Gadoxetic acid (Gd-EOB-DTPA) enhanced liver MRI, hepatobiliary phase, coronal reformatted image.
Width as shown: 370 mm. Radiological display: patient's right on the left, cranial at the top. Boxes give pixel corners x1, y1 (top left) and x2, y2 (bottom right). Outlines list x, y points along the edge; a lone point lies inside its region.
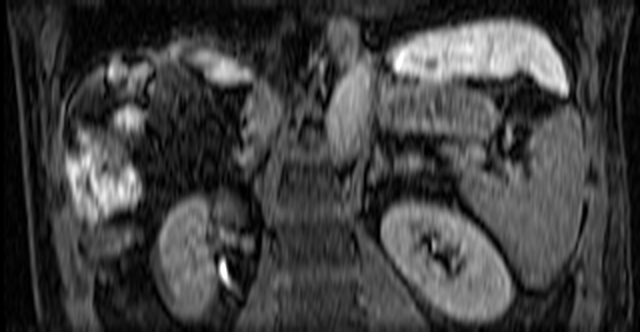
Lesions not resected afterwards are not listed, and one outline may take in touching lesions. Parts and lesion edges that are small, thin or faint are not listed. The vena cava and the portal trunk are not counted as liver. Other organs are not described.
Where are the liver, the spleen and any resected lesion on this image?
The liver occupies x1=396 y1=21 x2=565 y2=92. Spleen: outline 559,109 571,110 579,131 581,206 575,219 575,242 555,273 543,281 543,289 534,289 536,281 478,211 466,182 469,171 476,176 498,176 501,187 528,182 532,141.
This slice passes through no resected lesion.